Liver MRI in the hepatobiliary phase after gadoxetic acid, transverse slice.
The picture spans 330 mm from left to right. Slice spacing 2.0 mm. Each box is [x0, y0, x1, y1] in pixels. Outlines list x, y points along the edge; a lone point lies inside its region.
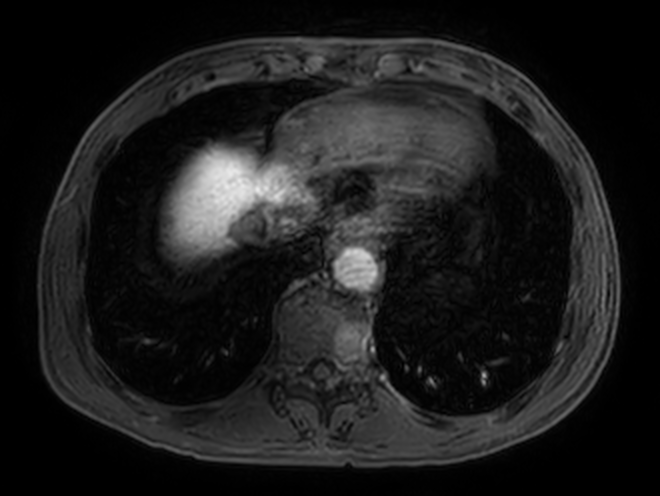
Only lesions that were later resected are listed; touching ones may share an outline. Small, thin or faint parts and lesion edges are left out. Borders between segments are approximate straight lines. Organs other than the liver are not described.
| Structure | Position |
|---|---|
| segment 4 | outline 210,150 227,150 243,156 259,174 263,195 252,199 243,209 230,199 194,163 |
| segment 7 | outline 212,238 221,238 223,240 223,245 215,251 206,251 205,253 198,253 197,255 190,255 189,257 182,255 181,251 170,247 176,244 211,240 |
| segment 8 | outline 192,164 233,200 241,211 227,226 223,237 170,245 166,235 170,198 182,174 |
No resected lesion lies on this slice.